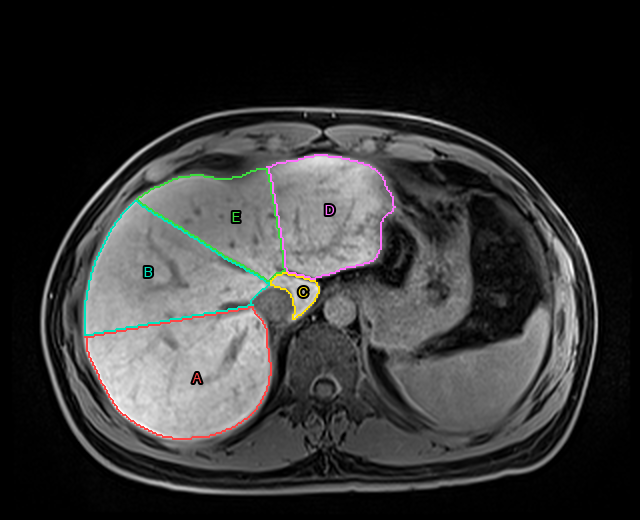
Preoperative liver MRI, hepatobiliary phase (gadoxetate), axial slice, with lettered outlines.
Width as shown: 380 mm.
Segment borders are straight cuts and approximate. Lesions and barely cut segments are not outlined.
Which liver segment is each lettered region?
A: segment VII
B: segment VIII
C: segment I
D: segment II
E: segment IV